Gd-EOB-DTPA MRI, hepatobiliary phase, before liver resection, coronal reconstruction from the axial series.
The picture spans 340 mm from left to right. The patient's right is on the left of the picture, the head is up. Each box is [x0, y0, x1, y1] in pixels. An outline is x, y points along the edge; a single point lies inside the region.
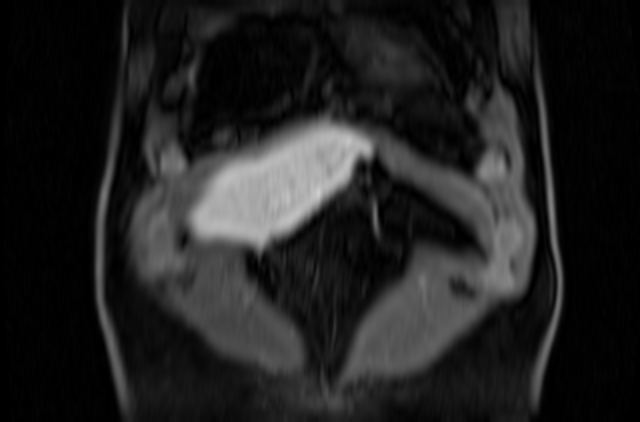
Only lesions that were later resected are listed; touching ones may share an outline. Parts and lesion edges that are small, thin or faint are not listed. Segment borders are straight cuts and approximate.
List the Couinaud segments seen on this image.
Segments II, III and IV.
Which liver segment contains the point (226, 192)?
Segment IV (left medial section).